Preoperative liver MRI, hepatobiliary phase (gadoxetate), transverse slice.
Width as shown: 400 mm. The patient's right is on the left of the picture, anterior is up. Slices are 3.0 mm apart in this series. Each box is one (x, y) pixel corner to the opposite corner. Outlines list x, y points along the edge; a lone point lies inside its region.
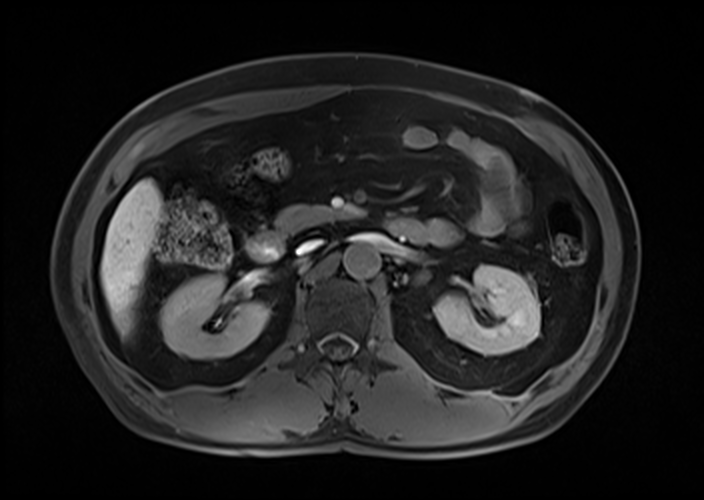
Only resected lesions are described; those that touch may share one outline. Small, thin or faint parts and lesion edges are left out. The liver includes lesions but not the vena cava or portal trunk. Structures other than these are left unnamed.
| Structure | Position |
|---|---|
| liver | (102, 178) to (161, 333) |
| right back muscle group (paraspinal) | (170, 372) to (331, 439) |
| left back muscle group (paraspinal) | (344, 370) to (507, 441) |
This slice passes through no resected lesion.